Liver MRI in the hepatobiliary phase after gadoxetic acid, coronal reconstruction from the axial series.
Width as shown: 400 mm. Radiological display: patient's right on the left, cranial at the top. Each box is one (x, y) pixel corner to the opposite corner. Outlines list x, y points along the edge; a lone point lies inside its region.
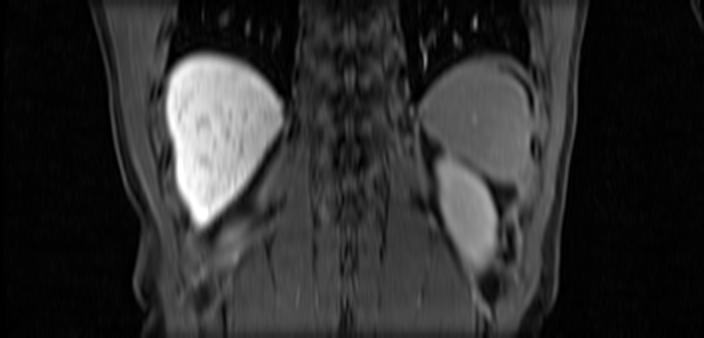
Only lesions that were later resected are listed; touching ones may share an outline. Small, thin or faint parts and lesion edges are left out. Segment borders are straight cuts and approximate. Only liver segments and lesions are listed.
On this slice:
- Couinaud segment VI: outline 175,153 260,153 261,157 233,199 223,205 206,226 197,226 176,183
- Couinaud segment VII: outline 191,53 240,58 243,63 253,64 255,74 265,75 267,88 275,91 281,107 281,125 269,138 264,152 173,153 174,143 166,120 168,70